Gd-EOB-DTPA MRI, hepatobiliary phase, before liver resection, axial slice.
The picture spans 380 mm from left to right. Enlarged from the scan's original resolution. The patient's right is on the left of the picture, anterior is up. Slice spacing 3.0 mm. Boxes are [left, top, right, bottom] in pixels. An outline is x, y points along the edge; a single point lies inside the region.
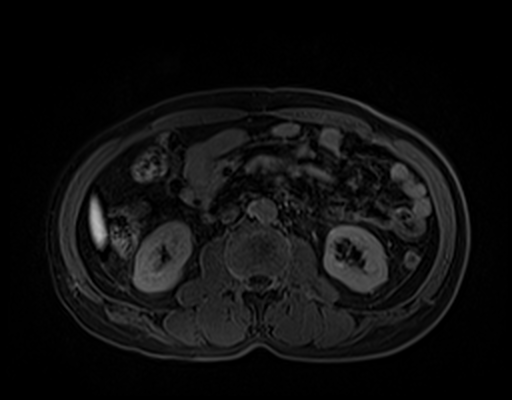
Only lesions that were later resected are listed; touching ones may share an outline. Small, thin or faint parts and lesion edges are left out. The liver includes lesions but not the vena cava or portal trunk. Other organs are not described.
Liver: outline 94,200 95,200 95,207 97,208 97,213 99,214 99,217 101,218 101,223 103,224 103,229 101,230 101,239 99,241 94,237 94,232 92,231 92,220 90,219 90,212 92,211. Right back muscle group (paraspinal): outline 210,296 223,296 224,300 233,300 249,306 249,331 243,339 233,345 218,345 215,341 182,343 164,329 162,324 168,314 182,308 193,310. The left back muscle group (paraspinal) is seen at outline 298,298 313,300 316,310 329,304 345,312 351,318 351,333 329,347 318,347 315,341 305,345 278,341 266,317 268,304 277,300 285,304 289,312 292,300.